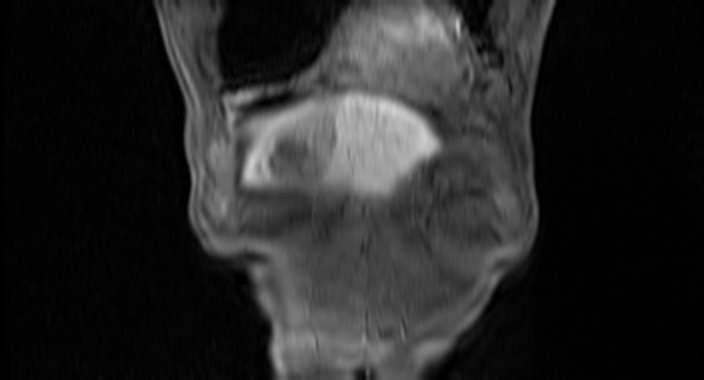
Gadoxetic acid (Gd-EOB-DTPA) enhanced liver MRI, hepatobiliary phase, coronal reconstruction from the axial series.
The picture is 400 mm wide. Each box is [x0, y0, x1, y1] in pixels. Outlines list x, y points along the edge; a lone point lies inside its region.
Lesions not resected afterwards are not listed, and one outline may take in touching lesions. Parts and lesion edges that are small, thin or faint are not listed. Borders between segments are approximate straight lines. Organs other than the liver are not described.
Segment 2 lies at outline 351,90 366,90 369,95 396,95 399,100 406,100 409,106 417,106 428,121 435,122 433,141 321,142 322,122 328,120 334,95 348,95. Segment 3: outline 317,142 434,142 437,151 429,152 422,163 416,163 415,178 408,184 397,184 392,194 347,194 344,184 321,184 318,178 300,172 310,158 313,163 318,156. Segment 4 lies at outline 311,95 333,98 327,120 321,122 315,151 299,170 305,178 297,178 290,189 247,189 242,164 254,141 254,122 273,111 286,111. The liver lesion lies at outline 277,132 307,138 312,173 307,173 305,178 272,178 266,164, in segment 4, measuring 31 mm on this slice, darker than the surrounding parenchyma.